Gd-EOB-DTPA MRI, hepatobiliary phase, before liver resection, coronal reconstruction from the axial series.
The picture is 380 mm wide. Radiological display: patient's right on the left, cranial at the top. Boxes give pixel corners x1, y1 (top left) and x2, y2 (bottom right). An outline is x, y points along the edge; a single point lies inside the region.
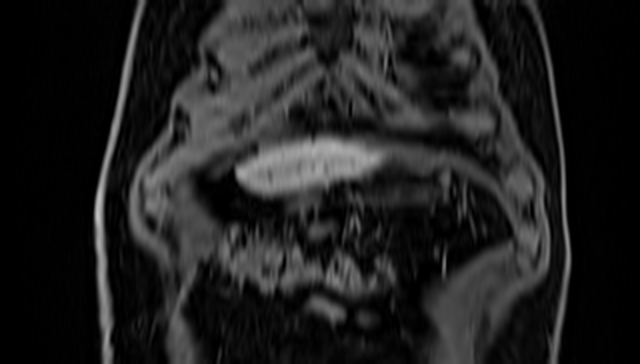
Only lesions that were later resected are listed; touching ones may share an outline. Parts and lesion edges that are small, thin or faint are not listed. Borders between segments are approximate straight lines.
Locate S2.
Outline 318,137 337,137 339,142 363,142 365,147 381,147 383,155 377,165 371,166 362,176 349,176 346,181 238,180 238,168 268,152 270,147 282,147 284,142 316,142.
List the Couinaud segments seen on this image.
S2 and S3.
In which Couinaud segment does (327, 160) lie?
S2.